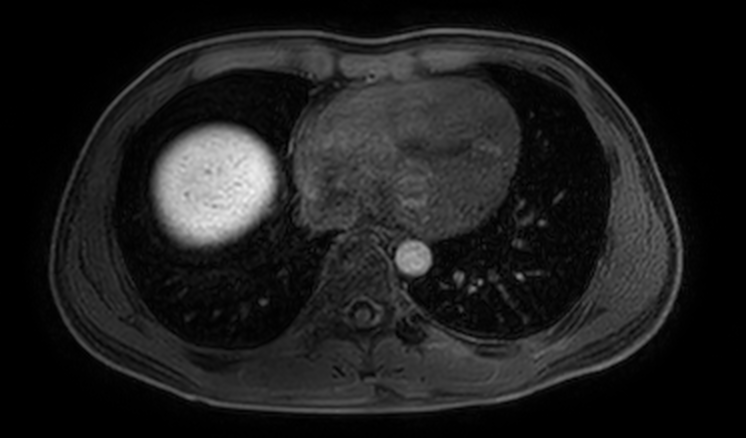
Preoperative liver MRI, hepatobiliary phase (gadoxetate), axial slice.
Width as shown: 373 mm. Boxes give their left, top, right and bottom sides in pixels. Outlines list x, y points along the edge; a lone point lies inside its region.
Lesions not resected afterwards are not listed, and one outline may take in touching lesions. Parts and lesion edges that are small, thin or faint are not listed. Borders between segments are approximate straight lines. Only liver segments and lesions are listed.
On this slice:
- Segment IV (left medial section): outline (202, 126) (237, 126) (255, 132) (275, 158) (277, 185) (188, 131)
- Segment VIII (right anterior section, superior): outline (180, 130) (187, 130) (277, 186) (257, 229) (213, 249) (186, 249) (164, 233) (150, 199) (150, 172) (162, 148)